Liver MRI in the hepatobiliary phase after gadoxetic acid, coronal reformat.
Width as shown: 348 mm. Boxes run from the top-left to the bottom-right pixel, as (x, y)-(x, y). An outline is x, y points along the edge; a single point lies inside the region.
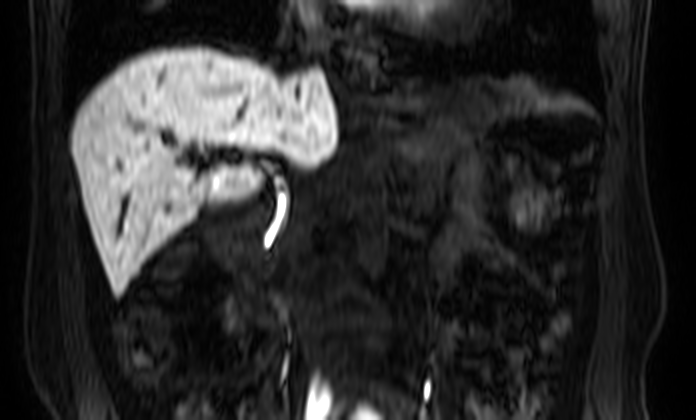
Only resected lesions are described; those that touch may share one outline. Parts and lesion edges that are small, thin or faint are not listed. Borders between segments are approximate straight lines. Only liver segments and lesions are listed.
Segment 1 occupies outline (296, 72) (324, 72) (329, 98) (337, 109) (335, 130) (341, 138) (327, 162) (318, 167) (283, 167) (282, 159) (252, 142) (254, 133) (280, 110) (284, 88) (298, 86). Segment 5 is seen at outline (71, 148) (176, 148) (197, 165) (195, 180) (237, 164) (265, 174) (248, 199) (201, 203) (203, 214) (153, 247) (116, 298) (92, 238). Segment 8: outline (187, 44) (214, 44) (221, 52) (256, 56) (261, 68) (279, 73) (271, 81) (277, 111) (253, 133) (251, 142) (257, 147) (246, 143) (72, 147) (70, 129) (78, 118) (74, 113) (108, 78) (107, 72) (137, 52).